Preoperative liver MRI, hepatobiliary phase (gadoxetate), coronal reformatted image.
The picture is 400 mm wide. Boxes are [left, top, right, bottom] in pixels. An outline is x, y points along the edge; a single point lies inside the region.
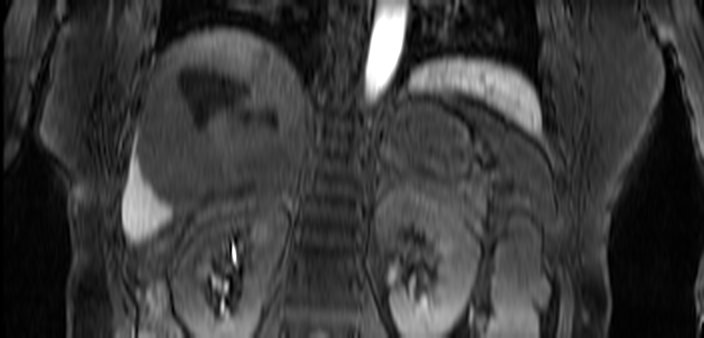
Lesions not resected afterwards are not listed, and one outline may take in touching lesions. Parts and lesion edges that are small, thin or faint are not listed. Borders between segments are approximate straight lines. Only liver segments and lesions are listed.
Couinaud segment II lies at (504, 87). Couinaud segment VI lies at (165, 180). Couinaud segment VII lies at (224, 87). The lesion occupies [134, 37, 315, 216], in Couinaud segment VII with extension into Couinaud segment VI, 112 mm across on this slice, hypointense to the surrounding liver.